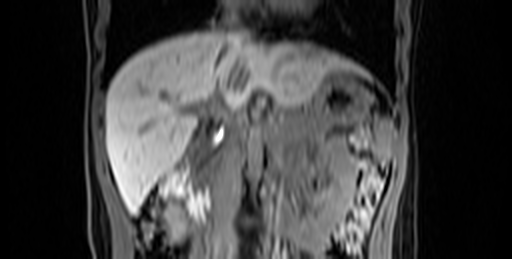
Liver MRI in the hepatobiliary phase after gadoxetic acid, coronal reconstruction from the axial series.
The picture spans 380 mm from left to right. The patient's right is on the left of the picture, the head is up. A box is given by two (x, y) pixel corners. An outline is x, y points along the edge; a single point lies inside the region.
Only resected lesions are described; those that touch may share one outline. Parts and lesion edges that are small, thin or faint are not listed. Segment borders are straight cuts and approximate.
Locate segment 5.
(106, 105)-(195, 213).
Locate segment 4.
Outline (225, 36) (238, 36) (239, 47) (237, 49) (237, 63) (220, 80) (216, 71) (216, 61) (220, 51) (218, 45).
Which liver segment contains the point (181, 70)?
Segment 8.
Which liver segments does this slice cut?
Segments 1, 2, 4, 5 and 8.